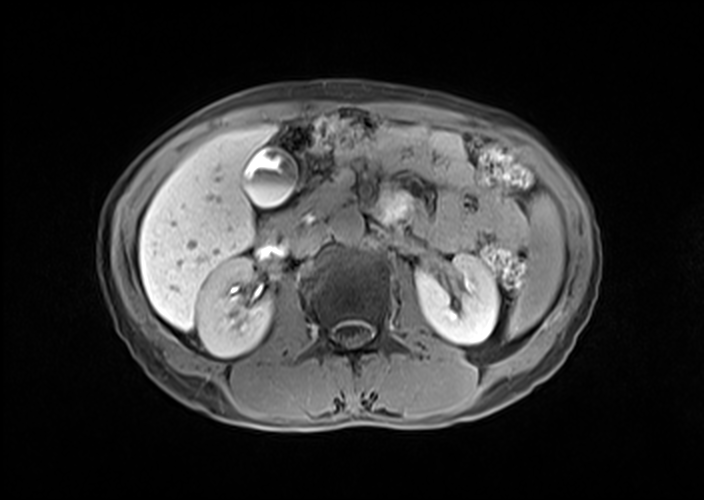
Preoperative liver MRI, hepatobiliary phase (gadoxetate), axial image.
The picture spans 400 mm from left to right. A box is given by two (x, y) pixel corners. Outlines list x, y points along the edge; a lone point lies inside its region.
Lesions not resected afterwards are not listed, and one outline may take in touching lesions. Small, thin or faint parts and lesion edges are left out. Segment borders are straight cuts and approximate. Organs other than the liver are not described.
Segment 4: outline (274, 126) (277, 126) (277, 131) (267, 141) (262, 141) (259, 147) (255, 149) (240, 133) (240, 130) (261, 130) (262, 128) (273, 128). Segment 5: outline (238, 132) (255, 150) (247, 156) (241, 170) (241, 189) (253, 210) (255, 222) (253, 245) (235, 253) (142, 275) (140, 230) (160, 190) (202, 144) (214, 136). Segment 6: outline (228, 254) (233, 255) (214, 267) (199, 288) (191, 329) (186, 331) (170, 323) (150, 303) (142, 276).
This slice passes through no resected lesion.